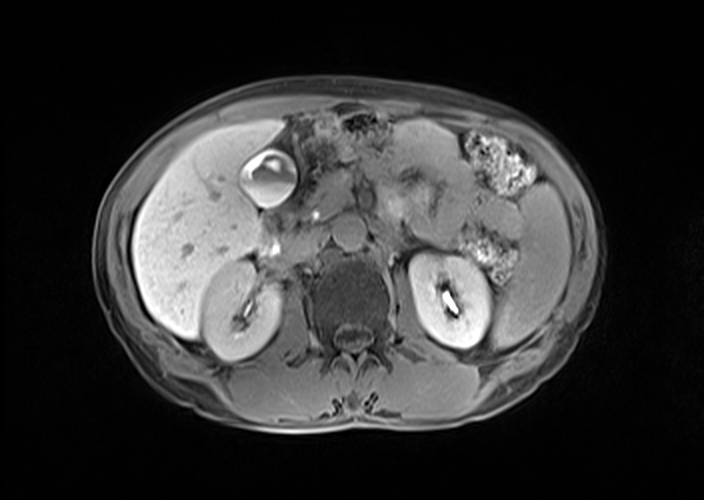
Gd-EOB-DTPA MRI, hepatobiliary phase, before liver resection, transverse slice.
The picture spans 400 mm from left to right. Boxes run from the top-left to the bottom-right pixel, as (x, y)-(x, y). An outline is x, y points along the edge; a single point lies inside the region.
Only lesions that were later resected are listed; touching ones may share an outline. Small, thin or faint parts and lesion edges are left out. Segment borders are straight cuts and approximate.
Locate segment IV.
Outline (256, 120) (279, 120) (285, 124) (285, 127) (275, 137) (272, 137) (269, 141) (264, 141) (257, 149) (252, 151) (230, 126) (232, 124) (249, 124).
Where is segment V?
Outline (228, 126) (253, 152) (241, 162) (235, 187) (259, 218) (263, 230) (261, 241) (251, 249) (138, 277) (134, 273) (132, 236) (142, 204) (166, 175) (170, 164) (188, 146) (202, 134).
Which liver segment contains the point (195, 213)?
Segment V.
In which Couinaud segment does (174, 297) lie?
Segment VI.
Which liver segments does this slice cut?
Segments IV, V and VI.